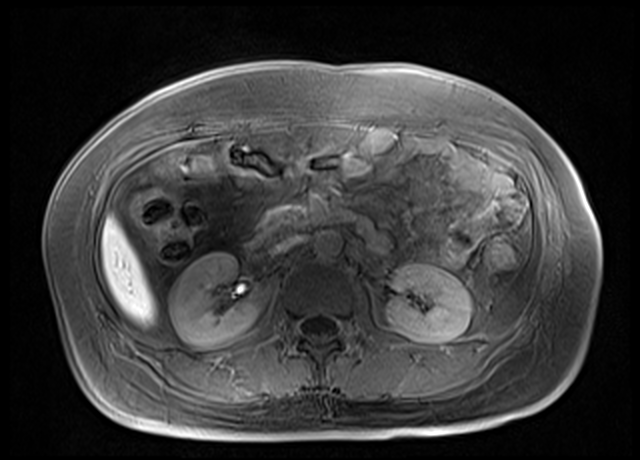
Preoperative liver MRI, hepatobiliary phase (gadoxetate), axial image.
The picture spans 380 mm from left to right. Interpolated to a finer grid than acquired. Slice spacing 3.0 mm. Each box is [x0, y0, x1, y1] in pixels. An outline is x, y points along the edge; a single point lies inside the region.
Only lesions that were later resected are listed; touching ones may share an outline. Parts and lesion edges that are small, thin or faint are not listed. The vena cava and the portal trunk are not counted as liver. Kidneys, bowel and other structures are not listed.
Liver: outline 108,220 123,234 141,270 153,306 153,315 147,321 130,315 110,285 104,265 104,228. The right paraspinal muscle group (erector spinae) is seen at outline 270,346 279,350 284,358 295,356 300,360 313,360 309,389 298,389 295,397 210,397 203,393 190,393 168,379 166,373 166,360 174,356 229,370 234,358. The left paraspinal muscle group (erector spinae) occupies outline 364,346 381,346 388,352 407,352 416,364 458,352 475,352 475,355 447,383 425,393 346,395 326,379 328,366 330,362 348,356 357,362.
No resected lesion lies on this slice.